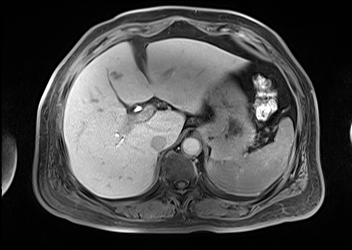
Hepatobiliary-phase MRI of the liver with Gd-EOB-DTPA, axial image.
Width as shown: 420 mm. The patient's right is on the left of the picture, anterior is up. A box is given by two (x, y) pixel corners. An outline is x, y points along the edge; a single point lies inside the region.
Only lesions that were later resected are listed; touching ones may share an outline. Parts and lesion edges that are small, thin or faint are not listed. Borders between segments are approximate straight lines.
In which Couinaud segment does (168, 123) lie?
Segment I.
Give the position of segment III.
Outline (170, 38) (185, 38) (207, 43) (233, 55) (244, 58) (248, 62) (243, 67) (223, 75) (216, 83) (206, 91) (197, 112) (190, 112) (176, 107) (168, 101) (155, 95) (151, 78) (148, 73) (147, 46) (152, 42).
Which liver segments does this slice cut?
Segments I, III, IV, V and VI.